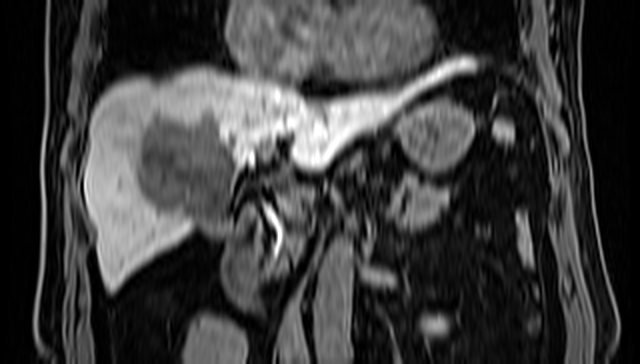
Gd-EOB-DTPA MRI, hepatobiliary phase, before liver resection, coronal reformatted image.
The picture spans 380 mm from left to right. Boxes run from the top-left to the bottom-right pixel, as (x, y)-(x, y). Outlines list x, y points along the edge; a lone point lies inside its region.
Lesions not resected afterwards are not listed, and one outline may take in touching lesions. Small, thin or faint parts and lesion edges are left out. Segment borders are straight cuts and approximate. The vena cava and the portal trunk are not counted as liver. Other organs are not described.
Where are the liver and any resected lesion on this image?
The liver occupies outline (441, 61) (475, 64) (369, 125) (324, 171) (301, 171) (289, 141) (257, 151) (235, 168) (230, 206) (195, 216) (188, 237) (116, 292) (104, 286) (84, 200) (86, 147) (96, 102) (115, 81) (204, 66) (332, 106) (333, 96) (355, 91) (402, 91). The focal liver lesion is seen at outline (203, 106) (213, 107) (221, 140) (233, 147) (227, 198) (231, 205) (217, 216) (156, 216) (156, 208) (146, 200) (136, 180) (144, 135) (140, 127) (147, 121) (190, 121), located in Couinaud segments V and VIII, measuring 73 mm on this slice, hypointense to the surrounding liver.